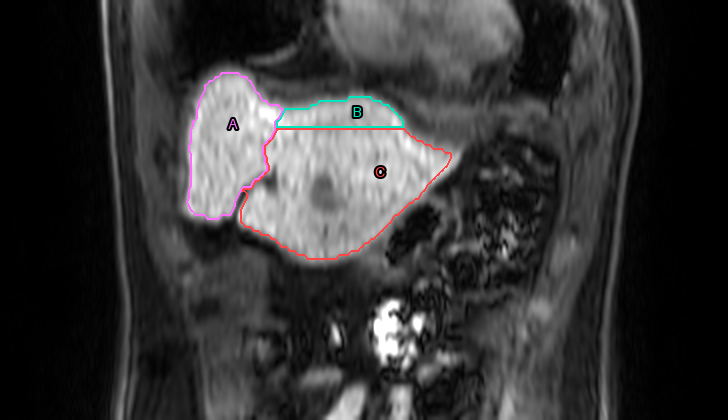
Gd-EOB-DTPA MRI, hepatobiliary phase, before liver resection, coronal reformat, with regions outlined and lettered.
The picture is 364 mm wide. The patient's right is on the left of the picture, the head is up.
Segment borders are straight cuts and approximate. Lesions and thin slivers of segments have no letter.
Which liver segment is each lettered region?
A: S4
B: S2
C: S3